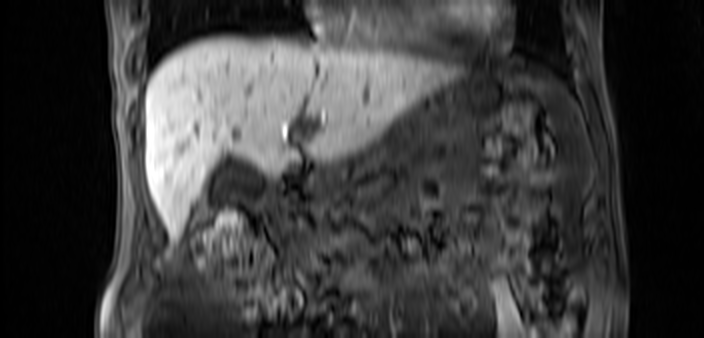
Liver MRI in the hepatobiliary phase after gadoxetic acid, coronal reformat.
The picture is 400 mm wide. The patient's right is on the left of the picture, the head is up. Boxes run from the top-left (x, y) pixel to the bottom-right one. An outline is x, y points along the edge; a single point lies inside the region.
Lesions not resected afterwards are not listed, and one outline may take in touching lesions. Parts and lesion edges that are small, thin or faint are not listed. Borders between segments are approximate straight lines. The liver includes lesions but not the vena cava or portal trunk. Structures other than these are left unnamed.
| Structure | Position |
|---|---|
| liver | outline 219,32 292,37 331,53 408,53 413,63 463,72 427,89 382,136 338,163 317,163 306,151 324,125 320,115 301,115 283,133 299,154 296,168 269,173 246,157 219,157 191,202 179,241 169,242 144,172 148,75 181,42 |